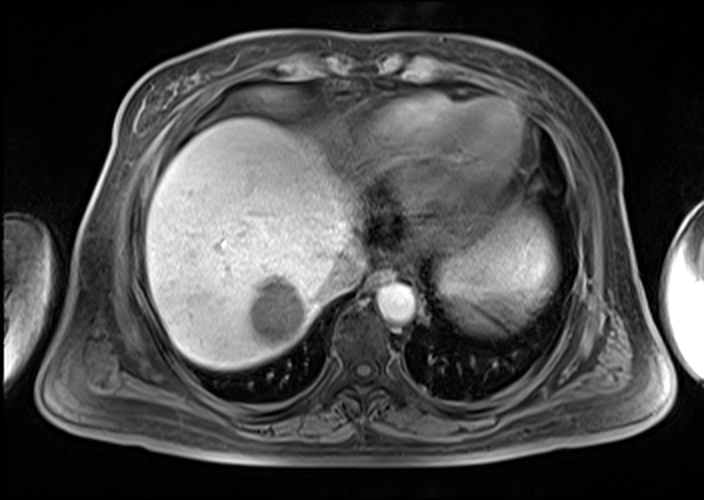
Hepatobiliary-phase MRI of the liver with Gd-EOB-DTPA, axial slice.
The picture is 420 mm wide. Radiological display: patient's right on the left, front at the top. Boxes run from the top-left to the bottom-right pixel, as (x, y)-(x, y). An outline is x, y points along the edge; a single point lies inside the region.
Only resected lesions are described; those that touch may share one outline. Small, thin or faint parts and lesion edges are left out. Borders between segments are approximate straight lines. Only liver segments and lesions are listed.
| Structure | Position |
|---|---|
| segment II | outline (524, 218) (539, 222) (551, 254) (551, 285) (541, 297) (529, 303) (480, 301) (442, 289) (440, 278) (452, 262) (471, 254) (506, 222) |
| segment IV | outline (232, 116) (265, 118) (309, 140) (321, 167) (341, 198) (343, 233) (335, 249) (322, 251) (271, 217) (264, 217) (170, 161) (202, 130) |
| segment VII | outline (316, 292) (319, 301) (305, 329) (277, 351) (241, 367) (210, 365) (182, 351) (168, 335) (166, 318) (156, 303) |
| segment VIII | outline (170, 164) (225, 192) (264, 218) (271, 218) (322, 252) (329, 252) (321, 276) (321, 289) (315, 293) (262, 293) (156, 301) (146, 263) (146, 230) (154, 190) |
| lesion | outline (268, 274) (285, 276) (299, 290) (305, 302) (303, 327) (297, 335) (281, 343) (262, 343) (248, 323) (252, 290) (256, 282); lying in segment VII with extension into segment VIII; 43 mm across on this slice; hypointense relative to the liver |